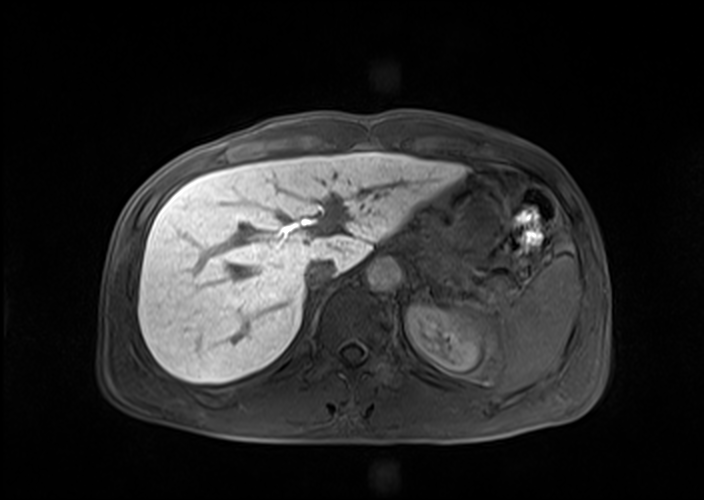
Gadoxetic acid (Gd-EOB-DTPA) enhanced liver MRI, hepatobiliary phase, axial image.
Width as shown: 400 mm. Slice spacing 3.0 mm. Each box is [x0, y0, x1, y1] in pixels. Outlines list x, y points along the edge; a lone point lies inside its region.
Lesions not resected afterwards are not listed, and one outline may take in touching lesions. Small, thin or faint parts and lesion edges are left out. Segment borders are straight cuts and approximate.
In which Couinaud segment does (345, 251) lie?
Segment 1.
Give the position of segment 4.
Outline 298,156 333,156 339,208 337,233 310,239 226,171 226,168 240,164.
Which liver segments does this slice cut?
Segments 1, 2, 4, 7 and 8.